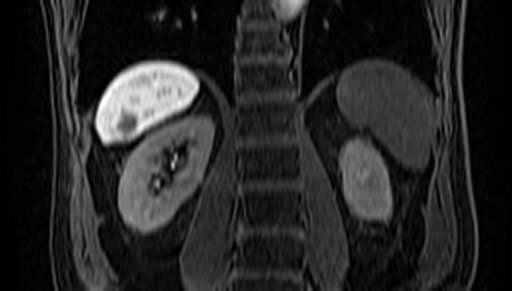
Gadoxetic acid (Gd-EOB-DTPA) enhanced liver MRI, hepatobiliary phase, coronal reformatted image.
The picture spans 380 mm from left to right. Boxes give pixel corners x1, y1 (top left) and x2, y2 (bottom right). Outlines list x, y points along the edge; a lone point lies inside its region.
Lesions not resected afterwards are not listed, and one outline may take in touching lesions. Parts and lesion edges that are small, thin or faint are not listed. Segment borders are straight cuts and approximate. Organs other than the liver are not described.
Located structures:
- Segment VI (right posterior section, inferior): outline 99,105 187,105 187,107 182,112 175,112 167,120 161,120 159,124 151,124 149,128 143,130 141,136 135,136 133,140 115,140 113,144 104,144 96,128 96,114
- Segment VII (right posterior section, superior): outline 146,61 169,61 171,65 181,65 183,69 193,73 197,91 189,103 100,104 108,86 120,73 132,69 134,65 144,65
- Hepatic lesion: outline 125,113 132,113 133,120 139,122 139,124 135,124 133,126 135,136 126,136 126,134 124,132 120,132 118,128 118,122 124,120; lying in segment VI; measuring 19 mm on this slice; darker than the surrounding parenchyma